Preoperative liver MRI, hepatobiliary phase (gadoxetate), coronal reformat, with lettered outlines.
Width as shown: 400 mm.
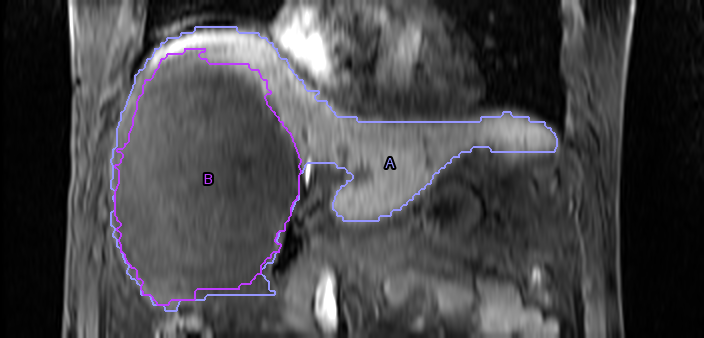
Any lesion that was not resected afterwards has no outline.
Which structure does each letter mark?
A: liver
B: focal liver lesion (later resected)